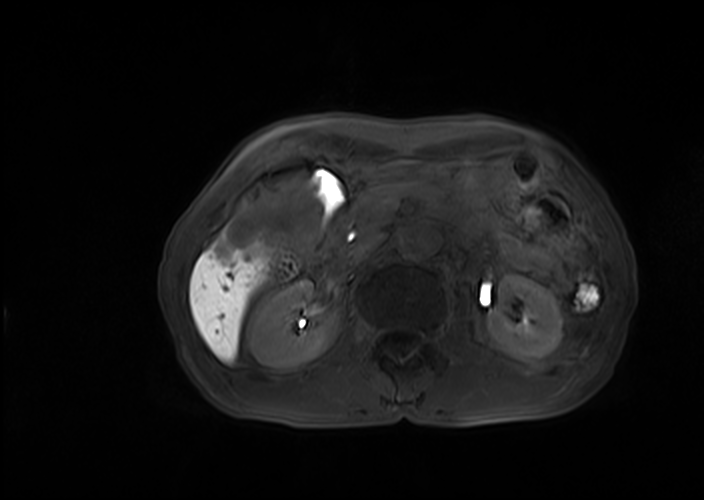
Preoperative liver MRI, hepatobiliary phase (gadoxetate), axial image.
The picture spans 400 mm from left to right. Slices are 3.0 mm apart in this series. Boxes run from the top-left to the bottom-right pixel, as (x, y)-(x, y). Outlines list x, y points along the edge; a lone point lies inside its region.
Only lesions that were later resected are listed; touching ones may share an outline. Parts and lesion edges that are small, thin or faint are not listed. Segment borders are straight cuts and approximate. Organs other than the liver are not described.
On this slice:
- Segment IV (left medial section): outline (280, 172) (293, 174) (300, 182) (305, 182) (307, 189) (311, 190) (319, 198) (321, 211) (318, 211) (315, 207) (312, 207) (299, 193) (296, 193) (285, 181) (282, 181) (276, 175)
- Segment V (right anterior section, inferior): outline (274, 174) (319, 212) (315, 243) (307, 251) (288, 251) (275, 263) (270, 263) (265, 279) (247, 292) (243, 303) (196, 317) (190, 301) (194, 266) (246, 205) (250, 194)
- Segment VI (right posterior section, inferior): outline (236, 304) (243, 305) (237, 322) (235, 349) (229, 357) (224, 357) (208, 343) (196, 318)
- Liver lesion: (214, 182)-(319, 263); located in segment V; 67 mm across on this slice; darker than the surrounding parenchyma